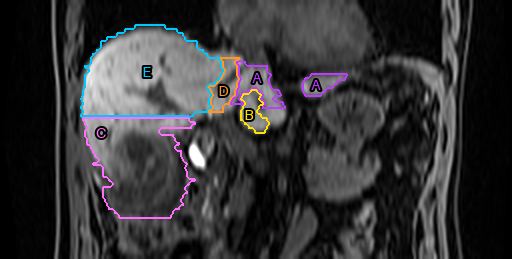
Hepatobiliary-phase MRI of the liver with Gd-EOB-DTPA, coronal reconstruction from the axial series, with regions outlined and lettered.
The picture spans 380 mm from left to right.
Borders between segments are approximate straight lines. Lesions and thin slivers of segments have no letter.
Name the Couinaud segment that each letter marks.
A: S2
B: S1
C: S5
D: S4
E: S8